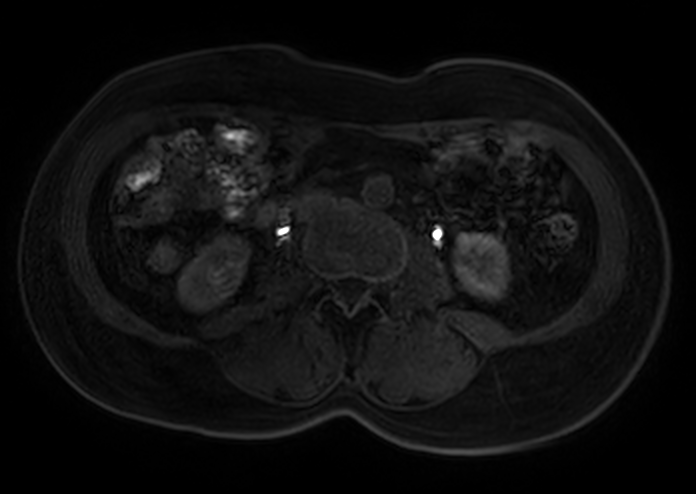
Liver MRI in the hepatobiliary phase after gadoxetic acid, axial image.
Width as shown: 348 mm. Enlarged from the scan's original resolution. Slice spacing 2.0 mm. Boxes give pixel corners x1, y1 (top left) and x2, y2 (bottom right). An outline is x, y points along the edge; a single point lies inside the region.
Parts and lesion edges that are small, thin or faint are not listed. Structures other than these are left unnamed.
{"right paraspinal muscle group": "outline 296,310 317,320 339,346 339,367 333,377 311,397 292,397 287,389 262,393 240,383 222,359 228,340 246,326 255,326 270,316 281,316 291,326", "left paraspinal muscle group": "outline 388,318 429,318 445,326 475,352 475,367 437,399 410,395 403,403 384,401 378,395 379,383 362,381 362,360 368,359 368,334"}